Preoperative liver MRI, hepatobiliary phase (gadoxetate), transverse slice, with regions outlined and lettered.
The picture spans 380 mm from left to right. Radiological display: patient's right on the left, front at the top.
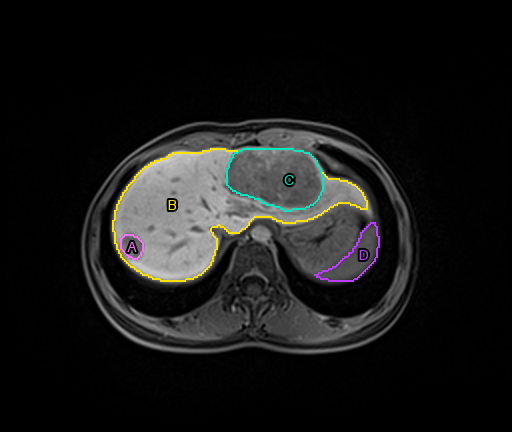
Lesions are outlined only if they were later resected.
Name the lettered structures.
A: focal liver lesion (later resected)
B: liver
C: focal liver lesion (later resected)
D: spleen